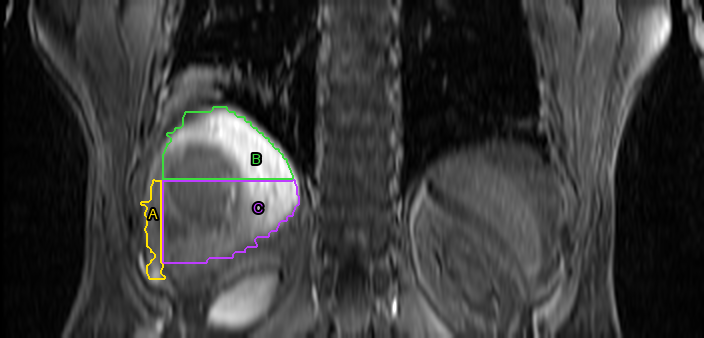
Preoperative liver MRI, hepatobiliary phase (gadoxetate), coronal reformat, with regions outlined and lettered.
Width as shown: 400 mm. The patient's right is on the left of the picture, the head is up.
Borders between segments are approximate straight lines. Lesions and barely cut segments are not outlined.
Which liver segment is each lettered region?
A: segment V
B: segment VII
C: segment VI